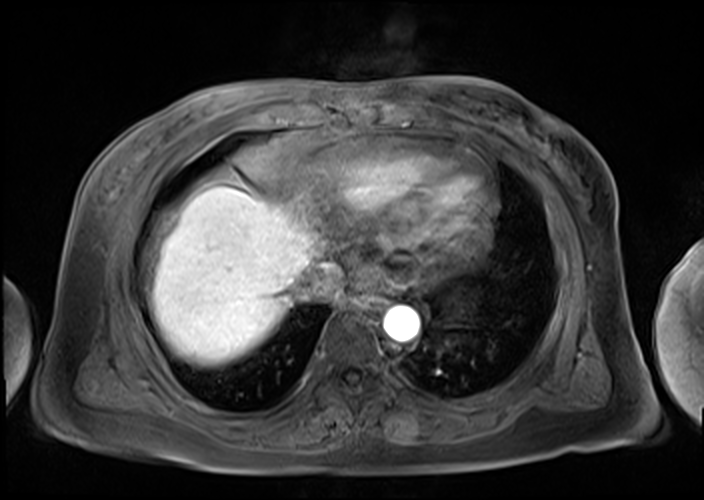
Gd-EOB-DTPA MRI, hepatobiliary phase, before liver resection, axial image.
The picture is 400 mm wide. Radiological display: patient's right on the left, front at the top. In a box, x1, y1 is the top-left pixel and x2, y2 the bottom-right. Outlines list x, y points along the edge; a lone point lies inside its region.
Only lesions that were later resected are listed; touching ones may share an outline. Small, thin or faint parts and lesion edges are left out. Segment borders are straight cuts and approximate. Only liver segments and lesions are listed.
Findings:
- Segment IV: outline 218,188 239,190 256,202 281,202 299,214 311,232 307,267 294,277 196,203 206,192
- Segment VII: outline 286,296 295,296 295,299 275,327 225,363 198,363 182,355 158,325 158,314 235,306 236,302
- Segment VIII: outline 190,204 201,206 212,218 263,252 276,266 289,272 295,278 293,295 156,315 154,274 162,240 174,231
No resected lesion lies on this slice.